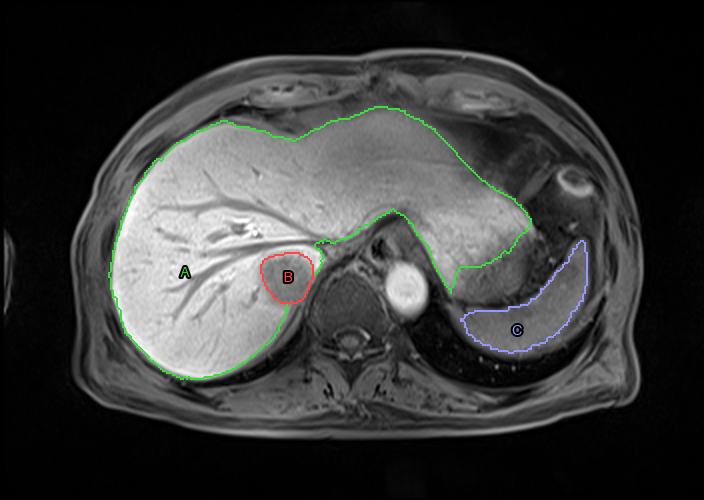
Hepatobiliary-phase MRI of the liver with Gd-EOB-DTPA, axial image, with regions outlined and lettered.
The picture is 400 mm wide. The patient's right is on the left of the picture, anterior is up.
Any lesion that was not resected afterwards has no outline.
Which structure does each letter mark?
A: liver
B: focal liver lesion (later resected)
C: spleen